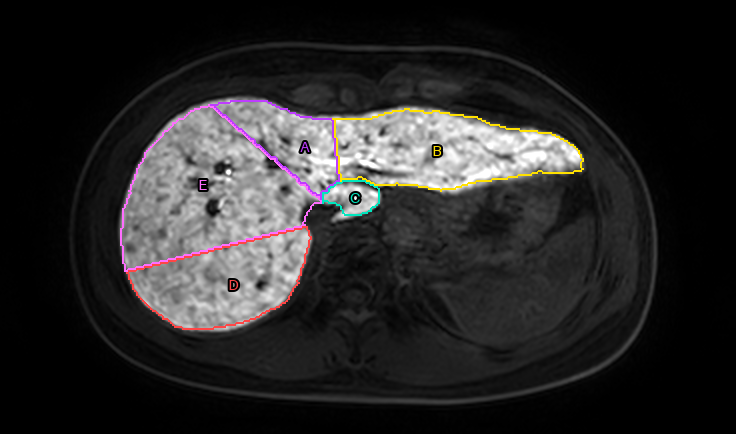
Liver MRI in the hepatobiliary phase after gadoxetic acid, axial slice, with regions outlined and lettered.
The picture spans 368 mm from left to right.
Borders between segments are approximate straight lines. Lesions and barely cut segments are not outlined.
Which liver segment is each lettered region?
A: segment 4
B: segment 2
C: segment 1
D: segment 7
E: segment 8